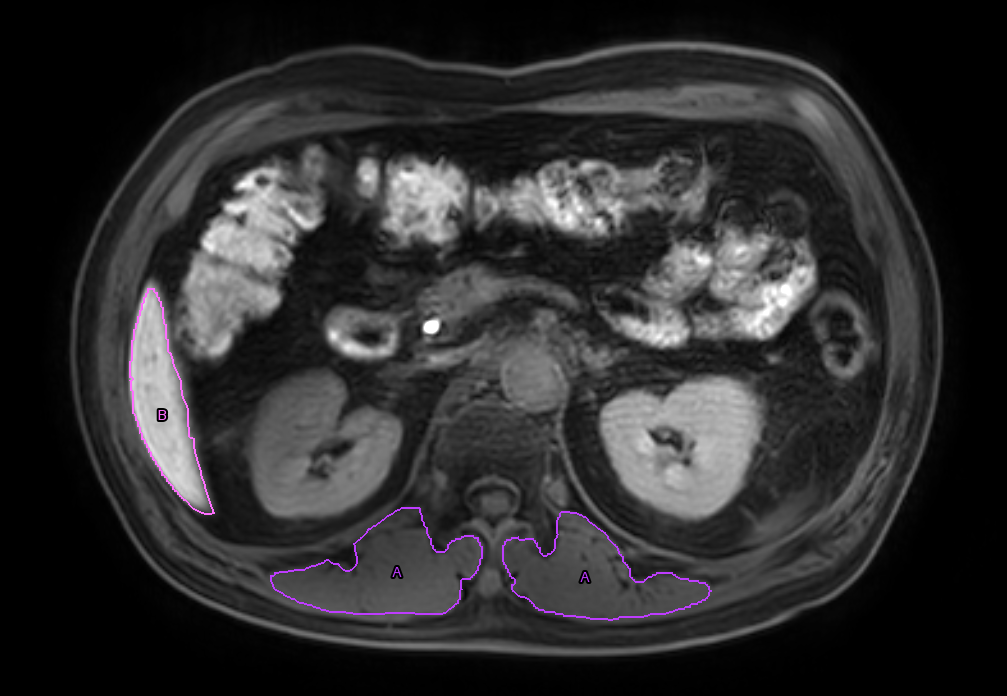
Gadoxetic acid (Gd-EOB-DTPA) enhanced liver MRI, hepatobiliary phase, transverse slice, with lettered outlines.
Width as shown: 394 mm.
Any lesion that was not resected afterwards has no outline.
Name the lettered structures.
A: paraspinal muscle group (erector spinae)
B: liver